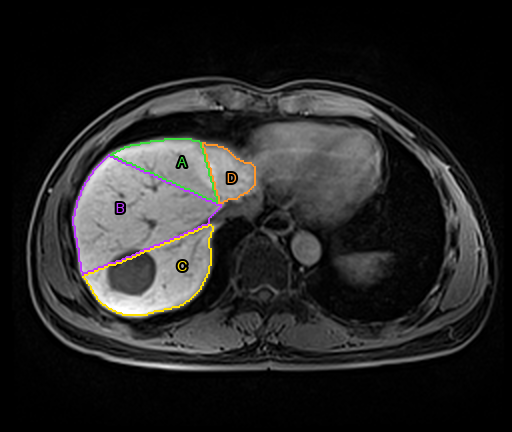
Preoperative liver MRI, hepatobiliary phase (gadoxetate), axial image, with lettered outlines.
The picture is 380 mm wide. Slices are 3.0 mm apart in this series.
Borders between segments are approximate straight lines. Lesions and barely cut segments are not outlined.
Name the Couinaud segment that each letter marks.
A: Couinaud segment IV
B: Couinaud segment VIII
C: Couinaud segment VII
D: Couinaud segment II